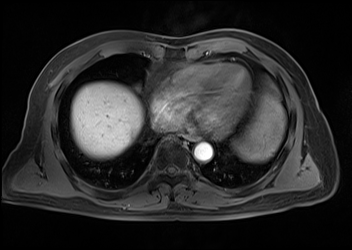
Gadoxetic acid (Gd-EOB-DTPA) enhanced liver MRI, hepatobiliary phase: 9 axial slices through the liver, ordered from head to feet.
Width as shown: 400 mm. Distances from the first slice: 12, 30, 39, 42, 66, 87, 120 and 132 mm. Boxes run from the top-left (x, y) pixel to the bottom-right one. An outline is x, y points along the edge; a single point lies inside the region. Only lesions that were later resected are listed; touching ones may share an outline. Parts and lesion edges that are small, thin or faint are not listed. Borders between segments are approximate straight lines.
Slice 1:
Seen here: segments IV, VII and VIII.
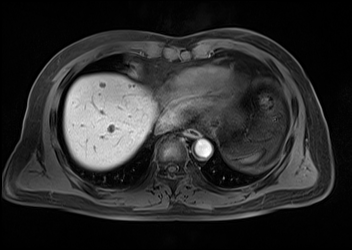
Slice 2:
Seen here: segments IV, VII and VIII.
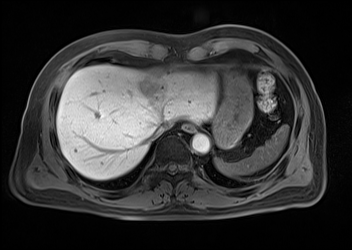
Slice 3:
Seen here: segments II, IV, VII and VIII. Hepatic lesion at (138, 77) to (158, 96) and (149, 65) to (162, 76), lying in segment IV, 24 mm across on this slice (largest piece), hypointense relative to the liver.
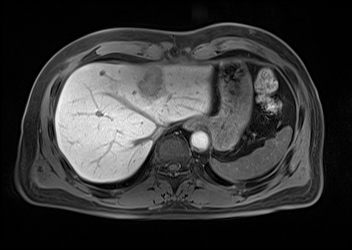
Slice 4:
Seen here: segments II, IV, VII and VIII. Hepatic lesion at (138, 66) to (162, 96), located in segments II and IV, measuring 36 mm on this slice, hypointense relative to the liver.
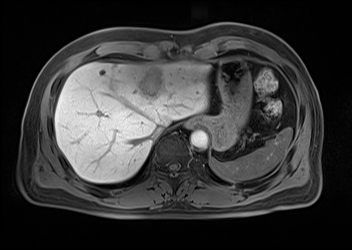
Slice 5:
Seen here: segments II, IV, VII and VIII. Hepatic lesion at (139, 67) to (162, 97), located in segments II and IV, longest diameter 36 mm here, hypointense relative to the liver.
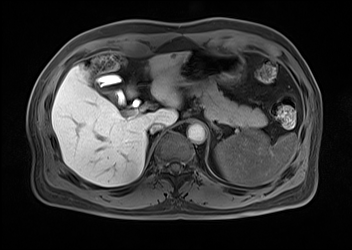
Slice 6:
Seen here: segments I, III, IV, V and VI.
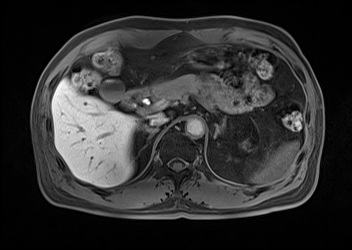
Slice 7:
Seen here: segments V and VI.
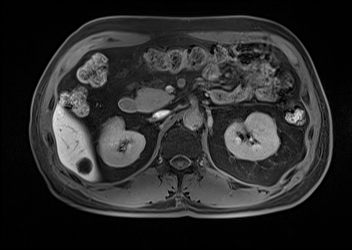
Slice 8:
Seen here: segments V and VI.
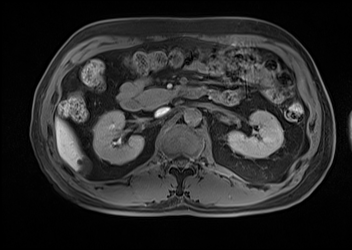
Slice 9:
Seen here: the liver.
Summary: hepatic lesion in segment IV with extension into segment II, up to 36 mm across; later resected. Pathology result on record: intrahepatic cholangiocarcinoma.